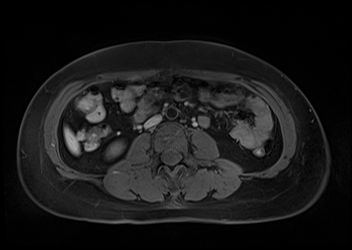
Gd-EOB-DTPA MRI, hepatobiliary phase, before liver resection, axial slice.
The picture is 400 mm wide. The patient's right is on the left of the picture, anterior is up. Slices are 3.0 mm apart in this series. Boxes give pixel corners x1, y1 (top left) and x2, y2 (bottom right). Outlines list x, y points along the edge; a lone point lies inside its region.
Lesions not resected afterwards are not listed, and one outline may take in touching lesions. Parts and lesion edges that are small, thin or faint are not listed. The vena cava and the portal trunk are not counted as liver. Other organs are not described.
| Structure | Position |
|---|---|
| liver | outline 64,126 67,127 70,130 72,134 76,139 79,145 78,154 75,154 74,152 67,145 66,139 65,138 65,133 64,132 |
This slice passes through no resected lesion.